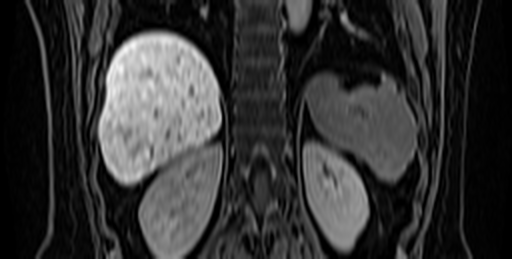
Hepatobiliary-phase MRI of the liver with Gd-EOB-DTPA, coronal reconstruction from the axial series.
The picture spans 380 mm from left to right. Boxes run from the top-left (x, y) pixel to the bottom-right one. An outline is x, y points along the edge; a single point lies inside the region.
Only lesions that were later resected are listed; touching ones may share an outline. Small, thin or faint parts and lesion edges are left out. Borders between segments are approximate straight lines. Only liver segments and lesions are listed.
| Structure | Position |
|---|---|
| S6 | outline 106,89 218,89 219,128 202,145 192,145 190,149 174,153 162,165 127,185 118,180 104,156 106,150 102,142 106,140 106,134 100,128 100,118 108,95 |
| S7 | outline 143,32 170,32 172,36 180,36 189,45 193,45 205,57 217,82 217,88 106,88 108,69 118,49 127,40 131,40 133,36 141,36 |
No lesion that was later resected is cut by this slice.